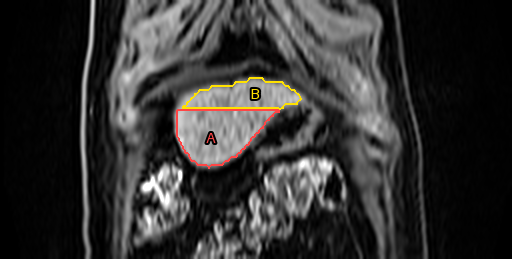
Gd-EOB-DTPA MRI, hepatobiliary phase, before liver resection, coronal reformat, with lettered outlines.
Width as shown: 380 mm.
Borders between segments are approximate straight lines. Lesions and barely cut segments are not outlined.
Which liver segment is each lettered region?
A: segment III (left lateral section, inferior)
B: segment II (left lateral section, superior)